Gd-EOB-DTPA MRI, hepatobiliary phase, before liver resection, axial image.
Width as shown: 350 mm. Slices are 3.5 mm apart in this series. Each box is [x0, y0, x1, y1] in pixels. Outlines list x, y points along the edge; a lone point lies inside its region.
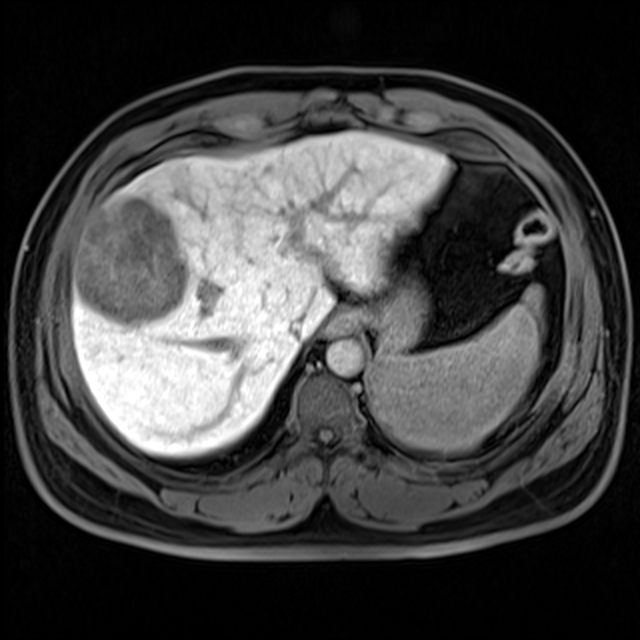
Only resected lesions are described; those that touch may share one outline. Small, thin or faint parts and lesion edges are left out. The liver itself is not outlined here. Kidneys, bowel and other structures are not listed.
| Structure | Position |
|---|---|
| spleen | outline 532,286 541,290 535,369 525,380 515,405 495,425 461,445 424,447 396,435 380,419 368,391 368,370 380,358 415,358 463,348 512,308 523,306 524,296 |
| liver lesion | [74, 194, 191, 331]; measuring 76 mm on this slice |